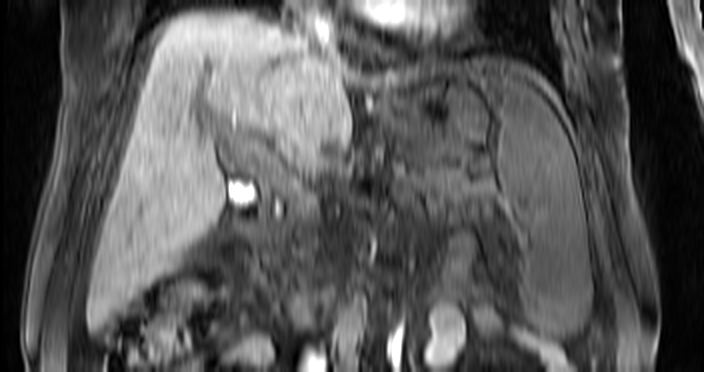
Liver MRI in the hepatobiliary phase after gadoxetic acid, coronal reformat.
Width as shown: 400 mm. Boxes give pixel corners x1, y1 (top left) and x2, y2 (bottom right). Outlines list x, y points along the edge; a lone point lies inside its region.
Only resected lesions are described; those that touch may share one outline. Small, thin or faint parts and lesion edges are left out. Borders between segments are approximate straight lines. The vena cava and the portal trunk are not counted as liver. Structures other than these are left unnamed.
Liver: outline 193,6 246,6 269,23 284,23 315,52 354,64 355,76 384,76 383,64 419,68 406,86 343,82 351,143 341,167 322,173 285,162 276,133 201,127 201,134 213,135 223,175 219,219 176,266 129,295 89,336 86,303 104,216 130,149 150,59 166,24. The spleen occupies outline 491,76 526,81 553,111 553,120 559,123 571,152 583,204 585,260 591,274 591,306 581,329 572,336 543,336 518,294 524,277 520,268 536,245 498,172 504,123. The lesion occupies outline 329,128 333,129 331,135 333,140 337,134 339,135 339,149 334,162 323,162 322,152 318,149 318,140 321,134 328,132, lying in S1, 20 mm across on this slice, darker than the surrounding parenchyma.